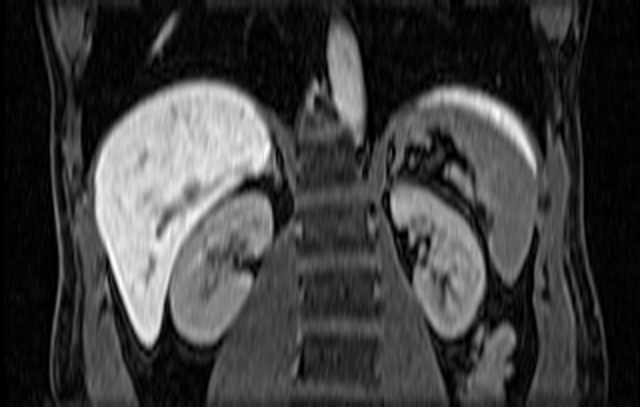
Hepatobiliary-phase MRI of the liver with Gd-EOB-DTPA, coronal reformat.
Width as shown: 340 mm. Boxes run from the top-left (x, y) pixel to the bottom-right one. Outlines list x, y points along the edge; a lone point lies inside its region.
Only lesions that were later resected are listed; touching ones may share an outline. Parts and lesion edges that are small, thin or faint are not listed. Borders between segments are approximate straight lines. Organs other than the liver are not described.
Couinaud segment II: outline 435,90 482,90 485,96 492,96 495,102 500,102 515,117 489,118 486,112 475,112 472,106 453,106 450,101 425,101 424,97 432,96. Couinaud segment III occupies outline 515,118 519,120 521,128 525,131 527,145 531,148 533,154 532,157 527,157 524,148 518,145 518,142 510,134 510,131 508,129 503,129 502,125 496,122 496,119. Couinaud segment VI: outline 99,164 261,164 256,174 245,174 236,186 230,186 211,202 179,244 169,272 161,320 150,344 145,344 136,332 98,224 96,171. Couinaud segment VII occupies outline 189,79 214,79 217,85 230,85 253,103 269,142 262,163 100,163 104,142 115,124 157,90 186,85.
No lesion that was later resected is cut by this slice.